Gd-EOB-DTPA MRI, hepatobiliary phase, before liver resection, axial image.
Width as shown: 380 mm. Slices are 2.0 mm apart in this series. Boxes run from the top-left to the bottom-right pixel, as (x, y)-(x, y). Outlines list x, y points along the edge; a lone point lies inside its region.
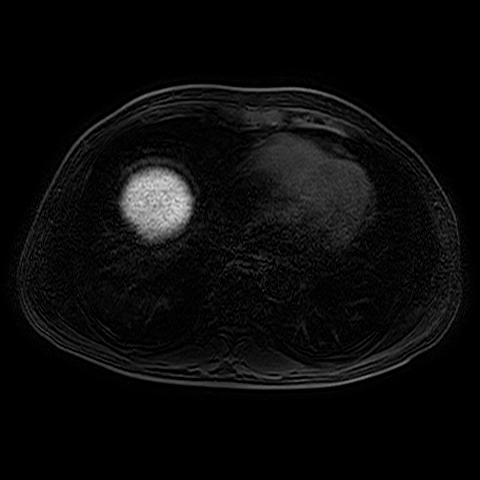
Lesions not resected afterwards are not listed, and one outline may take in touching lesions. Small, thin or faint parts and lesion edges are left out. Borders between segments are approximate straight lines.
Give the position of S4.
Outline (156, 169) (164, 170) (175, 175) (185, 186) (190, 201) (149, 172).
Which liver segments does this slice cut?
S4 and S8.
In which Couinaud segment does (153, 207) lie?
S8.